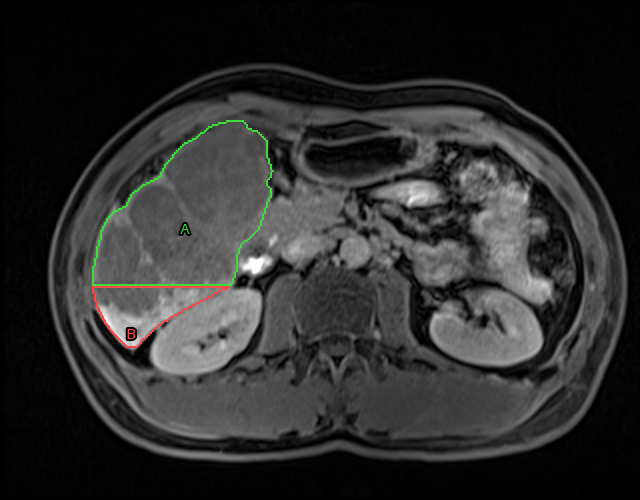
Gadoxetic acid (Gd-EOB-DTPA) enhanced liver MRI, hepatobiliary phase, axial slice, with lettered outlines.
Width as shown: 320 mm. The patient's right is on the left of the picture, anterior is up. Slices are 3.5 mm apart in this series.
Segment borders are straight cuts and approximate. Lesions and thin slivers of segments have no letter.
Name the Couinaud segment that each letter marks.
A: segment V
B: segment VI